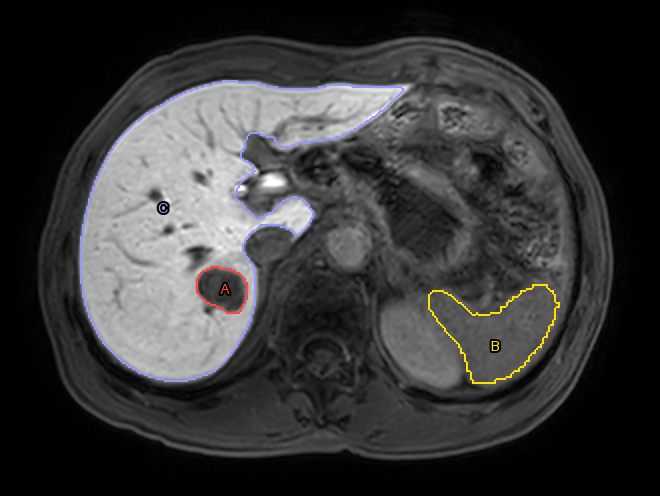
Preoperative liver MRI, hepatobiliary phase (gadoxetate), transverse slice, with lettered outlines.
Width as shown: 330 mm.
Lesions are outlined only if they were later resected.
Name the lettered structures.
A: lesion (later resected)
B: spleen
C: liver